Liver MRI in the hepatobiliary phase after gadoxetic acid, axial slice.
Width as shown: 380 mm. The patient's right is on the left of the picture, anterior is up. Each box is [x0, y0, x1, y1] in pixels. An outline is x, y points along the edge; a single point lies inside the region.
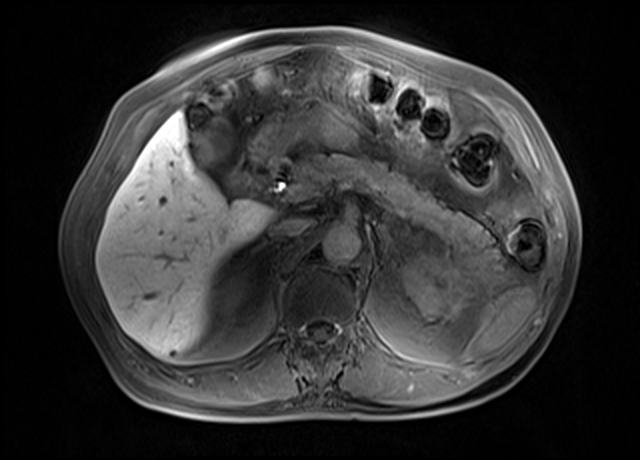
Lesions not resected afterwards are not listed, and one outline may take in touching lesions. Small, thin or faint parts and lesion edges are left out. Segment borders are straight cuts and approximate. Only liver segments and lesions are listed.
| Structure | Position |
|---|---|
| Couinaud segment V | outline 176,114 181,116 185,126 185,149 193,169 207,178 228,204 245,200 267,210 267,219 257,231 217,235 102,233 108,208 118,188 154,134 |
| Couinaud segment VI | outline 244,232 255,233 224,253 209,278 203,327 191,345 160,357 124,331 108,303 96,269 96,248 102,234 217,236 |
No resected lesion lies on this slice.